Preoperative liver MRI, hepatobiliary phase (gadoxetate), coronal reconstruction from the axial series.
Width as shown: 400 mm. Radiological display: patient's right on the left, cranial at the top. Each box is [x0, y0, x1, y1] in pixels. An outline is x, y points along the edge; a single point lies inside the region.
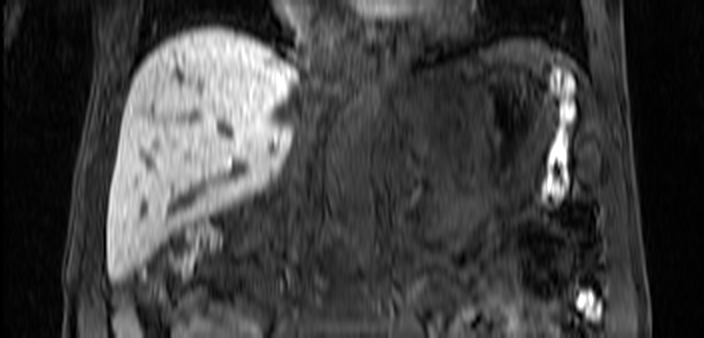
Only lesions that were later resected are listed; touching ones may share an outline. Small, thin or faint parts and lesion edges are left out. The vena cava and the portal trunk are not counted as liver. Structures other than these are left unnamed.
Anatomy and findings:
- Liver: outline 201,21 220,21 237,32 248,32 267,43 273,58 282,58 295,70 297,98 303,109 293,117 289,162 262,179 253,194 243,194 216,216 204,216 194,226 173,231 144,268 122,284 111,284 106,217 128,85 159,42 173,32 182,32 185,26 199,26 and point (444, 143)
- Spleen: outline 585,148 590,148 591,149 593,154 593,172 595,174 599,175 598,179 579,179 578,178 578,170 579,169 586,169 588,167 588,165 586,163 579,163 578,162 578,154 582,153